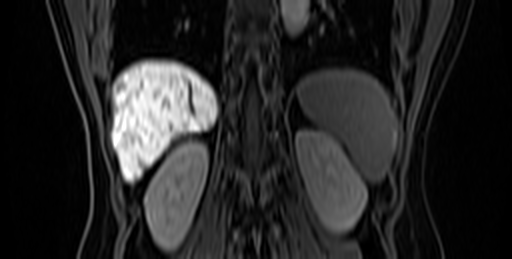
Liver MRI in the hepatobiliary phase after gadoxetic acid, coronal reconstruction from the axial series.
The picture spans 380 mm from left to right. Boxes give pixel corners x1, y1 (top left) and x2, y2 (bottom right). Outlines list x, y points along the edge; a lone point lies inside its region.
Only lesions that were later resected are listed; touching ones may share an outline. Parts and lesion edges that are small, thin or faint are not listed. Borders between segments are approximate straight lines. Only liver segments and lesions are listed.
Segment VI: (139, 142). Segment VII: (151, 90).